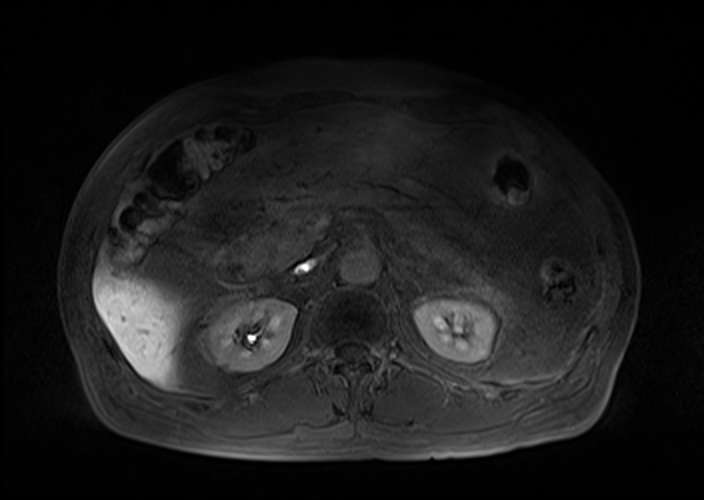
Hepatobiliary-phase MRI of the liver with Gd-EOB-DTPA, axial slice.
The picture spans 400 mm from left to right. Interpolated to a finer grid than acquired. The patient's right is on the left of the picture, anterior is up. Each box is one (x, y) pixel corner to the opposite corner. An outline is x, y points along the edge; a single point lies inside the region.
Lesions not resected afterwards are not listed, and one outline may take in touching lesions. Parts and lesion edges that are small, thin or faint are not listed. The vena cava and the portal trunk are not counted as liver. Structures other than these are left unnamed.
The liver occupies outline 98,254 105,254 110,278 141,278 173,290 185,302 187,319 179,332 177,379 173,387 154,385 153,379 142,375 132,365 98,309 94,299. Right paraspinal muscle group: outline 302,370 309,372 318,392 322,391 320,382 326,380 335,380 343,388 345,403 341,409 337,405 331,408 329,421 277,433 224,431 208,423 214,408 238,400 253,404 270,386. The left paraspinal muscle group is seen at outline 380,370 387,372 384,392 390,391 394,374 423,372 446,394 450,386 471,388 491,396 505,413 495,421 455,431 428,431 409,421 386,425 360,401 362,384.
No lesion that was later resected is cut by this slice.